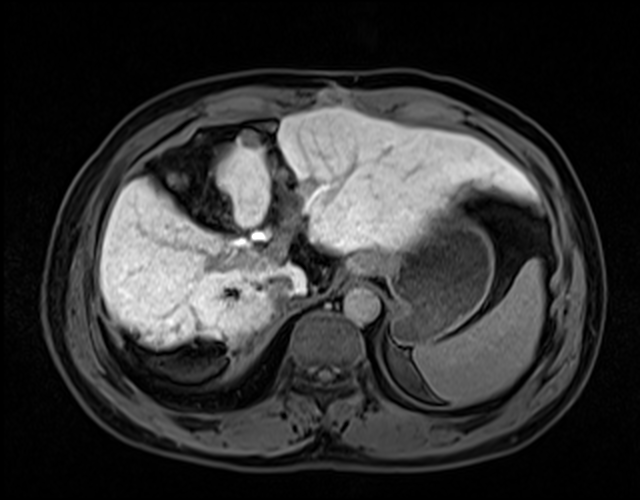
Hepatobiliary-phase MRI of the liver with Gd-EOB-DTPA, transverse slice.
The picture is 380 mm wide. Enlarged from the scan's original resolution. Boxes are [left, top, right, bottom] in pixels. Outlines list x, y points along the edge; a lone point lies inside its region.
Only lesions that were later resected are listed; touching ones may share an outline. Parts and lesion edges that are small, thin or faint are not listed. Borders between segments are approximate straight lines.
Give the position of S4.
Outline 242,132 253,132 257,136 269,174 267,209 261,221 251,227 244,227 236,221 232,198 218,183 218,166 232,151.
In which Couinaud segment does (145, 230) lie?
S8.
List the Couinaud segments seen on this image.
S1, S3, S4, S6 and S8.
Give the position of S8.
Outline 138,180 145,180 156,194 167,198 173,209 196,228 217,236 230,246 259,256 271,268 271,273 222,273 102,263 104,240 118,198 132,182.
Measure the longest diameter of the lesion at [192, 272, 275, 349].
About 52 mm.
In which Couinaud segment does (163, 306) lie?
S6.